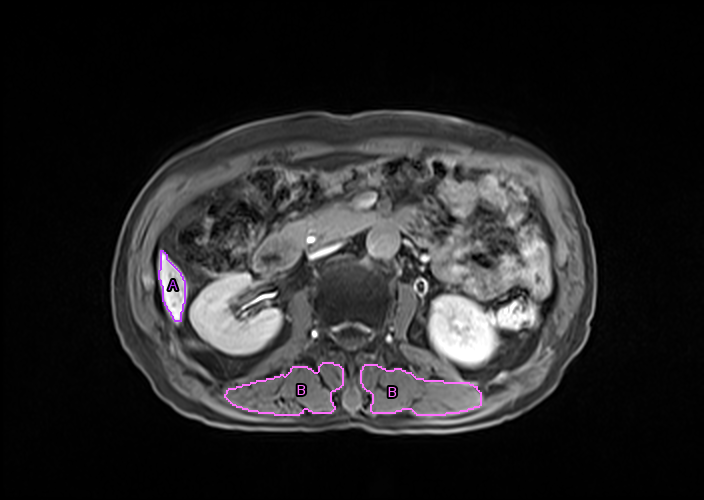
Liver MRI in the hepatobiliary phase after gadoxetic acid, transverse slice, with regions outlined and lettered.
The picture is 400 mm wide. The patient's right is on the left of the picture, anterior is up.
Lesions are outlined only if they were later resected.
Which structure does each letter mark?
A: liver
B: paraspinal muscle group